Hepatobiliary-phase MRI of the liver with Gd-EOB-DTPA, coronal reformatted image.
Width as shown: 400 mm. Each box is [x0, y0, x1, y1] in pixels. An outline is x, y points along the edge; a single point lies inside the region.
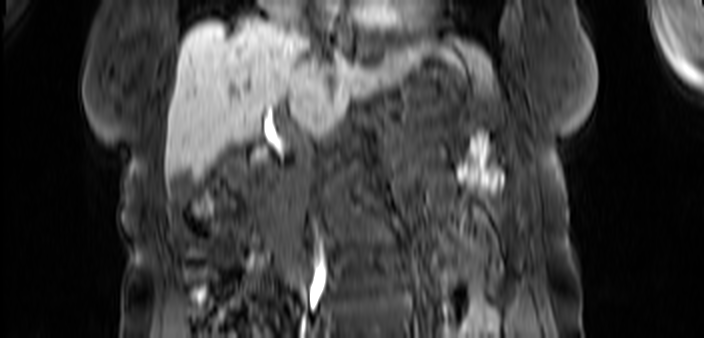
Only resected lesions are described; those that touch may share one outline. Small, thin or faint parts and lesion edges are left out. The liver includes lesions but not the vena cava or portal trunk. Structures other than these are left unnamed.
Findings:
- Liver: outline 201,21 220,21 226,37 294,32 311,53 327,54 332,99 341,58 355,69 382,69 395,53 420,53 423,61 379,78 378,94 351,94 326,136 305,131 291,106 263,115 261,130 240,152 221,152 209,165 201,199 169,216 164,149 174,70 184,38
- Liver lesion: outline 177,164 193,165 195,175 193,183 197,186 199,194 195,196 194,200 185,200 183,202 180,216 169,216 168,212 172,209 170,199 172,191 168,180; longest diameter 32 mm here; hypointense to the surrounding liver